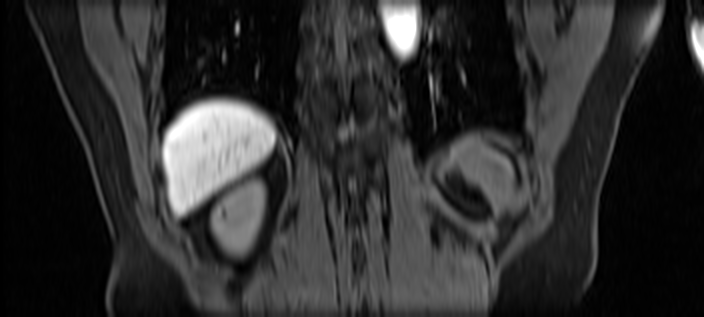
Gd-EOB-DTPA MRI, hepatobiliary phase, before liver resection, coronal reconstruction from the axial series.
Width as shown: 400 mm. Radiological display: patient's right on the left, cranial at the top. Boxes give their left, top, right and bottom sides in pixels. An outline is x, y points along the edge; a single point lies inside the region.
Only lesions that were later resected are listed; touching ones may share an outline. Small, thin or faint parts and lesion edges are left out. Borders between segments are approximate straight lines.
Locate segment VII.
Outline (203, 100) (236, 100) (239, 106) (250, 106) (253, 111) (258, 111) (259, 114) (264, 116) (265, 120) (269, 122) (269, 125) (174, 125) (174, 122) (178, 120) (179, 116) (182, 116) (185, 111) (190, 109) (191, 106) (200, 106).
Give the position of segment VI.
Outline (173, 126) (270, 126) (275, 135) (273, 146) (260, 163) (247, 168) (238, 179) (231, 179) (220, 189) (213, 189) (198, 205) (183, 210) (179, 216) (170, 204) (168, 175) (164, 167) (164, 144).
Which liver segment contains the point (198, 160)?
Segment VI.
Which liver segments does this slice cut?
Segments VI and VII.